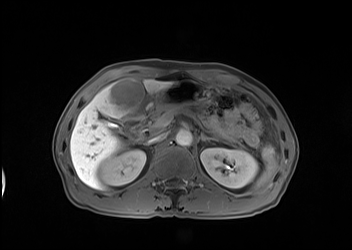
Gd-EOB-DTPA MRI, hepatobiliary phase, before liver resection, axial slice.
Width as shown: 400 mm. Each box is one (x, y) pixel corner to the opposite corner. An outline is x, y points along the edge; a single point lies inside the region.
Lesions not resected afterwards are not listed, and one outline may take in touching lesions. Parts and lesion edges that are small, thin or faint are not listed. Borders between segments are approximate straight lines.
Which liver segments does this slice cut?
Segments III, IV, V and VI.
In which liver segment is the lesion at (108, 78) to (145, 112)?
Segment IV.
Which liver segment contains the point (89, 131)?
Segment V.
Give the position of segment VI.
Outline 109,145 120,145 120,148 106,156 100,162 97,168 97,176 102,186 102,190 94,189 85,183 77,174 72,161 71,148.
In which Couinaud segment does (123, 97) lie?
Segment IV.
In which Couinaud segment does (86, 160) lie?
Segment VI.
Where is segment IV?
(92, 78) to (145, 119).